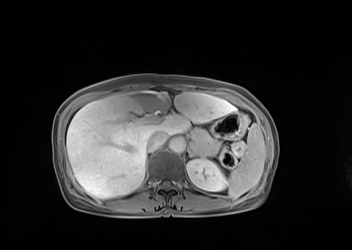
Gd-EOB-DTPA MRI, hepatobiliary phase, before liver resection, axial image.
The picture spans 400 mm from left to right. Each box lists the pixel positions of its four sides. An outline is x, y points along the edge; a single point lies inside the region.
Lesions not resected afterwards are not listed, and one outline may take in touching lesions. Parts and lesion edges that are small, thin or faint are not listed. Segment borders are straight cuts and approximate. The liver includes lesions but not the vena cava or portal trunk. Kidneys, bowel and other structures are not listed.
Liver: outline (183, 92) (219, 97) (237, 108) (237, 111) (206, 123) (193, 123) (190, 119) (191, 126) (184, 133) (169, 135) (162, 130) (155, 131) (147, 140) (143, 179) (133, 191) (115, 198) (90, 195) (76, 180) (67, 152) (67, 131) (74, 115) (91, 101) (121, 94) (140, 104) (147, 125) (159, 125) (167, 114) (182, 114) (174, 105) (174, 97). The spleen lies at outline (253, 126) (259, 127) (260, 134) (262, 135) (262, 165) (260, 166) (260, 170) (255, 181) (246, 190) (233, 194) (230, 190) (231, 175) (240, 165) (241, 161) (247, 156) (249, 149) (248, 134).